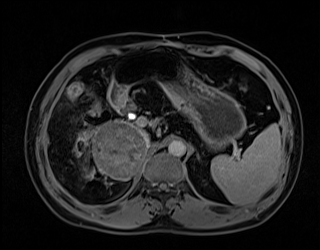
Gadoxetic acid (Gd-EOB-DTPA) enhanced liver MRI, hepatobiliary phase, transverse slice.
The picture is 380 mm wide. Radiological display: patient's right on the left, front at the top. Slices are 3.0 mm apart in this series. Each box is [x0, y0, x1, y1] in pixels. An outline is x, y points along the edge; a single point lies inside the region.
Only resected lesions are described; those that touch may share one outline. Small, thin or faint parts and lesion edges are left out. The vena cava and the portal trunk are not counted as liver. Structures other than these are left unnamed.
The spleen occupies outline 274,125 277,126 279,133 279,165 274,179 255,199 244,202 231,200 212,177 213,162 223,156 227,156 232,162 239,162 258,136. The hepatic lesion is seen at outline 109,121 128,122 139,132 147,144 147,153 142,166 135,175 130,176 127,179 113,178 108,174 101,174 92,158 92,136 98,128, 73 mm across on this slice.